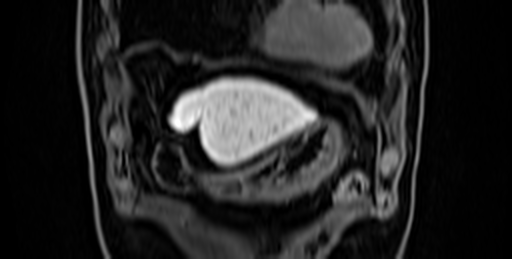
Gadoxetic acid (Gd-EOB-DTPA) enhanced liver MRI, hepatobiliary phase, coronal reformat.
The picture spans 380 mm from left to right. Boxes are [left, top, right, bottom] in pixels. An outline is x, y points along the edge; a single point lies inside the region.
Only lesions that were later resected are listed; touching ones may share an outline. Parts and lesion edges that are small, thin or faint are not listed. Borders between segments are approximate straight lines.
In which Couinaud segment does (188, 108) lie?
S4.
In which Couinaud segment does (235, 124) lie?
S3.
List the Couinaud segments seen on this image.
S2, S3 and S4.